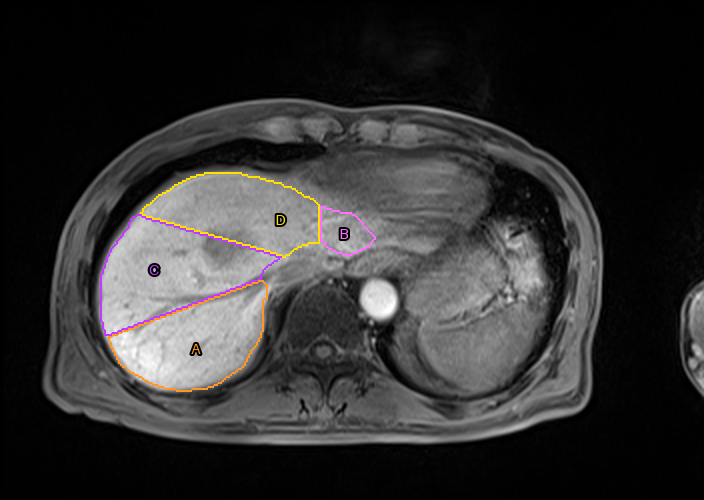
Gd-EOB-DTPA MRI, hepatobiliary phase, before liver resection, axial slice, with regions outlined and lettered.
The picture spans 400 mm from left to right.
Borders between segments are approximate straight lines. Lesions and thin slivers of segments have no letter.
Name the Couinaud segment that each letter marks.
A: segment VII (right posterior section, superior)
B: segment II (left lateral section, superior)
C: segment VIII (right anterior section, superior)
D: segment IV (left medial section)